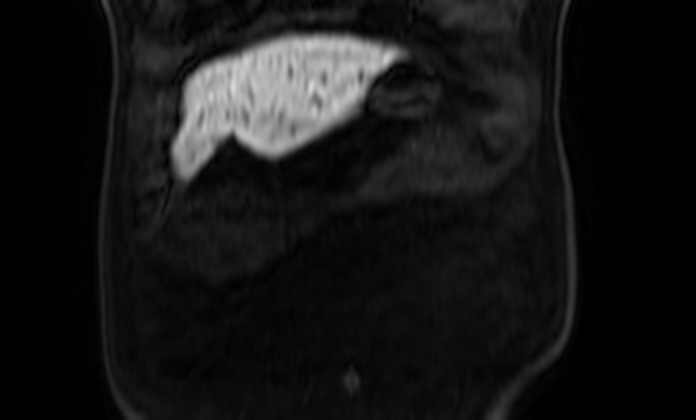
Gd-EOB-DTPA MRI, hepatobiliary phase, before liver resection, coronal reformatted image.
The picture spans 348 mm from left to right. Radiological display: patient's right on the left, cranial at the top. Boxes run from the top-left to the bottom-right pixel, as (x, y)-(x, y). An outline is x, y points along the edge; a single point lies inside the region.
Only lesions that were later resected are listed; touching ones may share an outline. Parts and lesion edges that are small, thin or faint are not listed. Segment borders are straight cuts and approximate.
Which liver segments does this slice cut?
Couinaud segments II, III and IV.
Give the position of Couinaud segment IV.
Outline (229, 52) (231, 114) (239, 130) (213, 145) (192, 179) (179, 179) (184, 169) (176, 166) (172, 149) (186, 122) (182, 113) (190, 110) (184, 97) (192, 94) (180, 89) (192, 88) (193, 72) (204, 72) (211, 60) (228, 60).
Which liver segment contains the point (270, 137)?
Couinaud segment III.
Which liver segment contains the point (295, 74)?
Couinaud segment II.
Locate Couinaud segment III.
Outline (236, 116) (357, 118) (343, 119) (338, 127) (329, 127) (316, 139) (301, 143) (296, 151) (287, 151) (280, 159) (261, 159) (253, 155) (244, 143) (236, 142) (234, 133) (240, 130) (234, 122).